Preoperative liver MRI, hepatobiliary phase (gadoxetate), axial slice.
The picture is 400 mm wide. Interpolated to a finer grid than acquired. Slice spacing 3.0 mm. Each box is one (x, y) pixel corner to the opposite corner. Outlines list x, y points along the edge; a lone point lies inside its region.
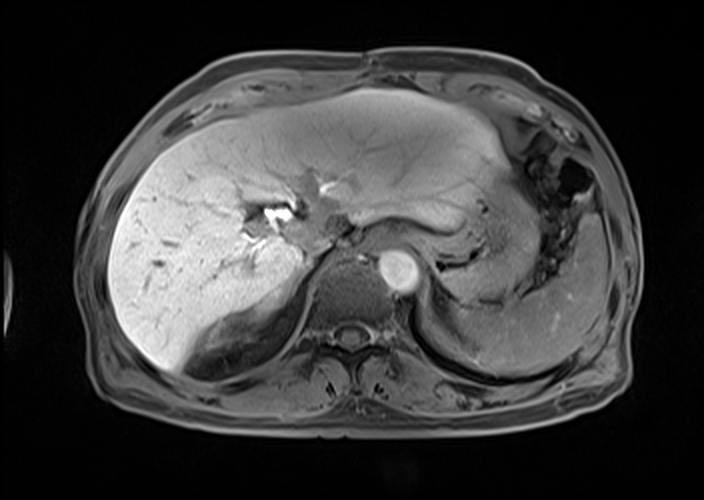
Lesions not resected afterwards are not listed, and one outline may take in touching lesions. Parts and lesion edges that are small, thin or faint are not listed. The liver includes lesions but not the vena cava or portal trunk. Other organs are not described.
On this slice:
- Liver: outline 360,88 413,90 487,112 507,169 493,176 475,213 453,231 403,215 358,227 301,201 246,203 241,231 248,238 277,234 301,250 301,263 273,295 214,321 179,373 154,365 122,331 108,293 108,248 146,168 216,120
- Spleen: outline 590,214 601,222 607,260 591,321 553,359 490,367 480,346 460,333 456,314 482,306 507,310 543,292 562,275 580,237 578,226
No resected lesion lies on this slice.